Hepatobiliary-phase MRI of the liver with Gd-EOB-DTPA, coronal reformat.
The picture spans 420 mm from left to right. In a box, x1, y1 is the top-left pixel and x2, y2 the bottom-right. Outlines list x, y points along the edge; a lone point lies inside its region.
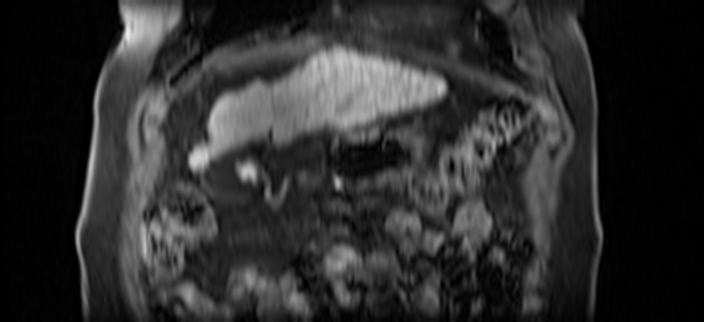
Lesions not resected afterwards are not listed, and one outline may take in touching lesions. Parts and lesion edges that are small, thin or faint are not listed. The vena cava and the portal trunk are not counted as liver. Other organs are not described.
The liver lies at outline 319,50 354,50 380,60 388,55 392,65 432,70 445,76 445,94 376,125 309,130 292,145 273,145 270,126 266,135 245,135 248,145 211,155 208,165 190,164 190,152 210,144 206,117 216,101 246,86 282,86.
This slice passes through no resected lesion.